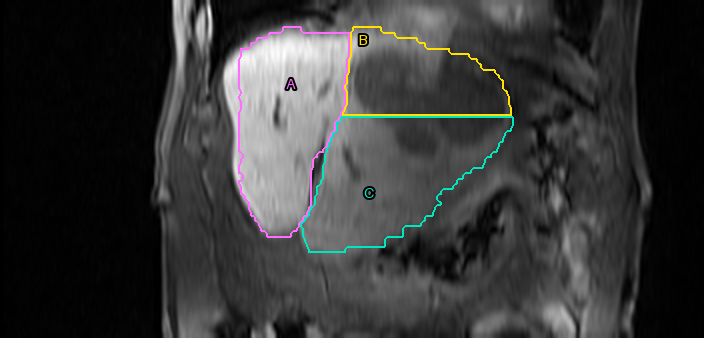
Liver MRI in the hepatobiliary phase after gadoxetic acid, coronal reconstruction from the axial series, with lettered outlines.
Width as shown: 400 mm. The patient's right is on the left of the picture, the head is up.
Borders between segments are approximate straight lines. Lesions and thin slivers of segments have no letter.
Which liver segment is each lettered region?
A: segment IV (left medial section)
B: segment II (left lateral section, superior)
C: segment III (left lateral section, inferior)